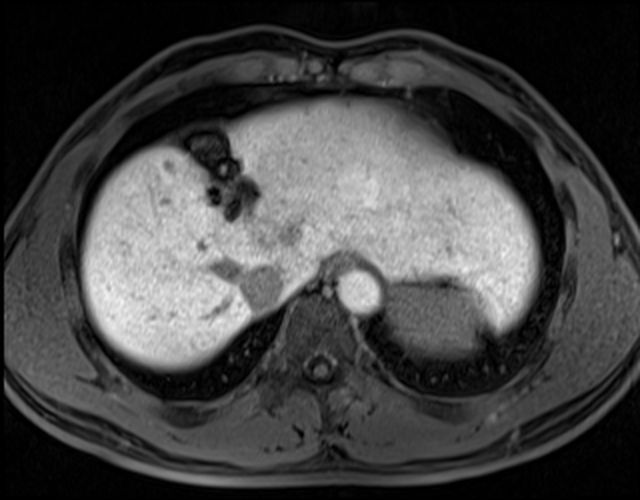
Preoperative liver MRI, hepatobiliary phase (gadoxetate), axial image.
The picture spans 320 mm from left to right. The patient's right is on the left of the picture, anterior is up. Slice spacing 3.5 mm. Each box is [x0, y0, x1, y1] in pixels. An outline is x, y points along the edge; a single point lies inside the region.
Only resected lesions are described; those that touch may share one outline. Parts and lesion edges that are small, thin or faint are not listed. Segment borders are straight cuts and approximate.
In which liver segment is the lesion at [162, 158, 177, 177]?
Segment VIII.
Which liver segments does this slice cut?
Segments I, II, IV, VII and VIII.
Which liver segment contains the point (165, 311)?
Segment VII (right posterior section, superior).